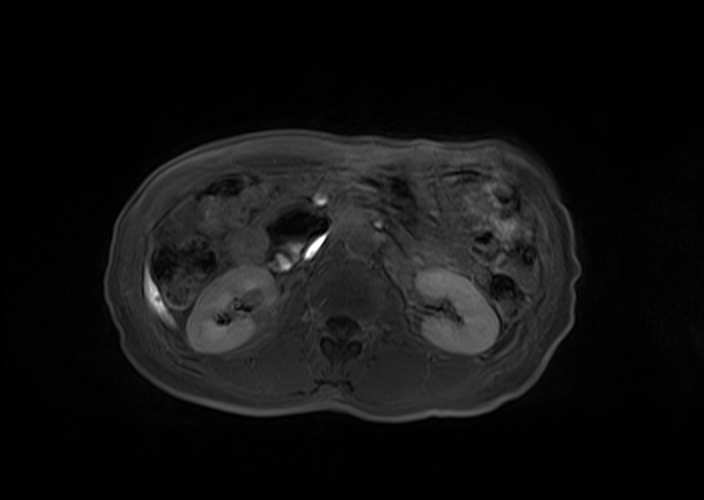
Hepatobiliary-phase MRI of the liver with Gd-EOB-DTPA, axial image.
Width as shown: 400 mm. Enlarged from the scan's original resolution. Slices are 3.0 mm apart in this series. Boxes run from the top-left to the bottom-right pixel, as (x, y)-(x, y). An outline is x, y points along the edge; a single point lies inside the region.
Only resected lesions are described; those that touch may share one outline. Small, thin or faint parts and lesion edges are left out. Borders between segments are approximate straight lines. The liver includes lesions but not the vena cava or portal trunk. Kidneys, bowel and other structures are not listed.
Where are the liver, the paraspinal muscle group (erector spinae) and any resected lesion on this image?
The liver occupies outline (144, 274) (149, 274) (153, 285) (157, 288) (157, 295) (159, 296) (159, 299) (167, 308) (167, 311) (173, 316) (173, 325) (168, 325) (164, 321) (164, 318) (156, 313) (156, 310) (152, 307) (152, 304) (148, 303) (148, 300) (146, 299) (146, 292) (144, 291). The right paraspinal muscle group (erector spinae) lies at (284, 368). The left paraspinal muscle group (erector spinae) is seen at (389, 375).